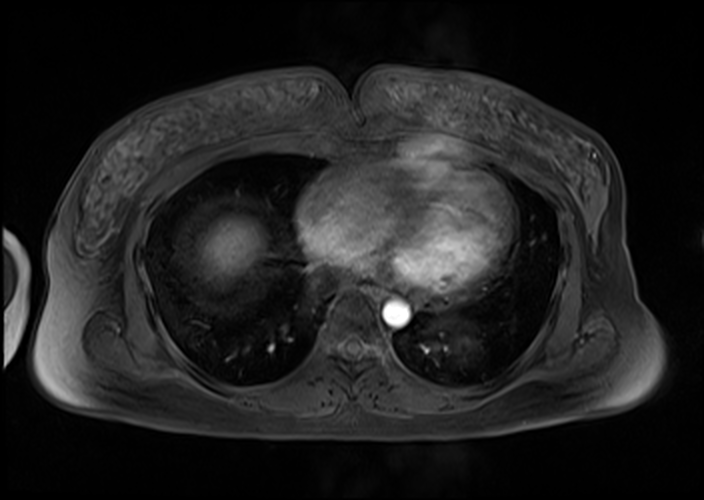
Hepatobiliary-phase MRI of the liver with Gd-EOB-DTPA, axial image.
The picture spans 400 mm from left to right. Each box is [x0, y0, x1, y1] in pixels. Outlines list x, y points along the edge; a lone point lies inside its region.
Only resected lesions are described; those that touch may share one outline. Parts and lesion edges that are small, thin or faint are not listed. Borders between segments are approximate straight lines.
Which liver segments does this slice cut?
S8.
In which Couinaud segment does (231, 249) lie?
S8.